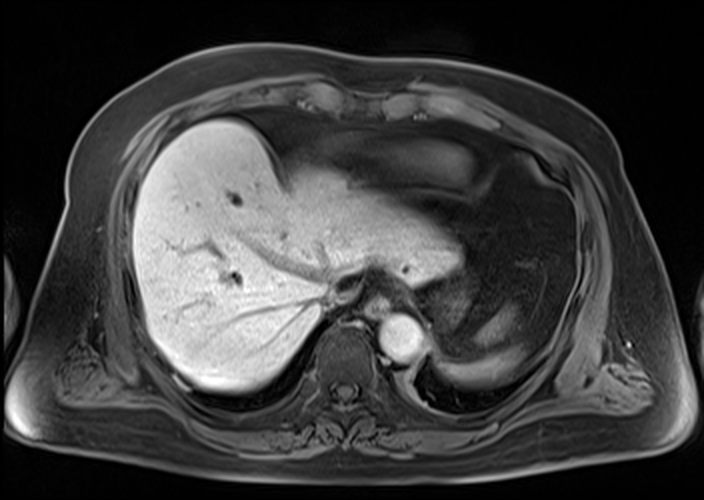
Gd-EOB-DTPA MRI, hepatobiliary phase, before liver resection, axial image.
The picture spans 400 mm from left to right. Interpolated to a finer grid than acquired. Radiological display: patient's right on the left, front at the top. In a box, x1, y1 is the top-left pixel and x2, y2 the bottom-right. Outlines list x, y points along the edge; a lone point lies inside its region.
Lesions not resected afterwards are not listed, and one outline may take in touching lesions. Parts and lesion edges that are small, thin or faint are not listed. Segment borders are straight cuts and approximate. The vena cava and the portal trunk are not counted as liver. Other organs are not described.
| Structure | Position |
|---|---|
| liver | x1=134 y1=120 x2=461 y2=391 |
| spleen | outline 500,352 513,352 513,357 510,357 509,363 505,367 500,367 497,373 491,375 468,375 467,373 465,375 454,375 448,371 448,366 479,364 480,360 484,358 499,356 and outline 506,304 513,304 515,306 515,317 511,320 509,327 503,332 503,335 497,339 480,339 478,337 480,328 483,328 486,324 489,324 494,319 494,316 499,314 500,310 |
This slice passes through no resected lesion.